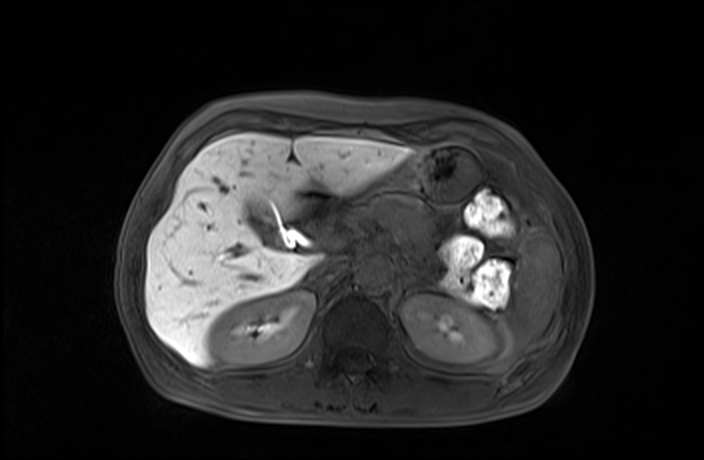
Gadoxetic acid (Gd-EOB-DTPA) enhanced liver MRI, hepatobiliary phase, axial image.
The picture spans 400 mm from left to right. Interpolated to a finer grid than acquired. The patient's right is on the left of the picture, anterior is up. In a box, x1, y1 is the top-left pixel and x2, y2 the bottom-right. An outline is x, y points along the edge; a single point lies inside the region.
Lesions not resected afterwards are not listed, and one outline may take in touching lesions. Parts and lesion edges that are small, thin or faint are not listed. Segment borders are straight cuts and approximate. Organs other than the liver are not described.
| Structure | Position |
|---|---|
| segment III | (340, 165) |
| segment IV | (258, 163) |
| segment V | (210, 228) |
| segment VI | (181, 309) |
No resected lesion lies on this slice.